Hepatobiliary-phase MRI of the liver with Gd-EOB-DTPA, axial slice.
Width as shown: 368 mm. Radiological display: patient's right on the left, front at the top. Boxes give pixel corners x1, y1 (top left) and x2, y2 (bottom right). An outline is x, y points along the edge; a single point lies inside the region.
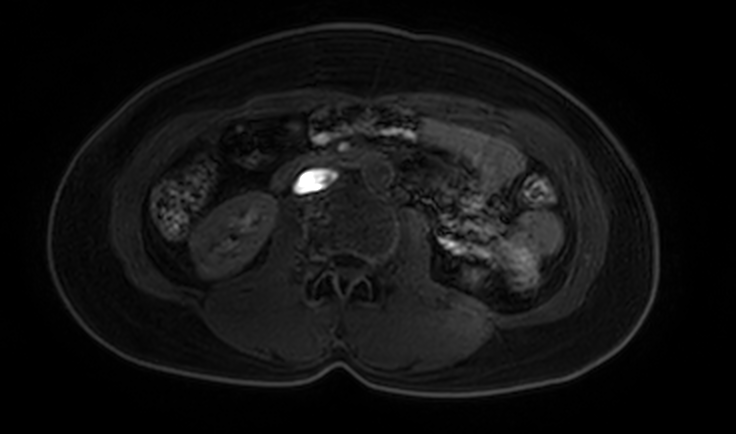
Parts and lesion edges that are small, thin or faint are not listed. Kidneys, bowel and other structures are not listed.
The right paraspinal muscle group is seen at outline 282,268 310,300 331,306 337,314 333,341 309,359 282,357 281,353 250,357 214,331 204,315 206,304 218,294 265,282. The left paraspinal muscle group is seen at outline 398,286 417,296 426,308 455,308 485,318 491,326 487,343 447,367 425,373 416,373 409,365 388,367 366,361 356,345 356,332 346,323 346,310 350,302 381,306.